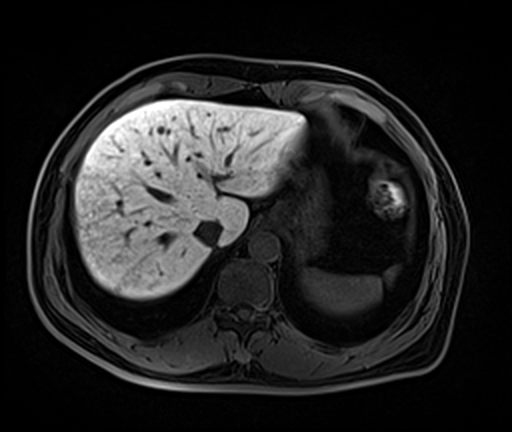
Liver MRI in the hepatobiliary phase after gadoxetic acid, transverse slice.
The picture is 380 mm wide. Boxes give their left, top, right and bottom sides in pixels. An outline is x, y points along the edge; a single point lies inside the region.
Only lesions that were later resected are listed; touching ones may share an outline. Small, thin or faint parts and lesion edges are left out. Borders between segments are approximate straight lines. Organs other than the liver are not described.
Segment I (caudate lobe) occupies left=210, top=196, right=249, bottom=245. Segment II (left lateral section, superior) is seen at outline (178, 100) (253, 106) (299, 114) (303, 118) (301, 137) (275, 185) (267, 193) (251, 197) (224, 193) (218, 187) (218, 176) (215, 173) (212, 175) (202, 155). Segment IV (left medial section) lies at outline (164, 100) (177, 100) (213, 176) (215, 191) (219, 197) (209, 210) (209, 219) (148, 187) (137, 177) (90, 151) (98, 136) (112, 122) (142, 106). Segment VII (right posterior section, superior) lies at outline (186, 234) (193, 234) (209, 248) (209, 253) (187, 281) (155, 297) (128, 297) (104, 287) (92, 275) (82, 255) (86, 252) (153, 242). Segment VIII (right anterior section, superior) occupies outline (88, 152) (205, 219) (197, 224) (193, 233) (82, 253) (76, 227) (74, 192) (78, 174).